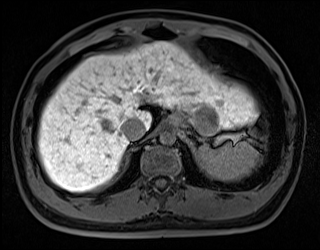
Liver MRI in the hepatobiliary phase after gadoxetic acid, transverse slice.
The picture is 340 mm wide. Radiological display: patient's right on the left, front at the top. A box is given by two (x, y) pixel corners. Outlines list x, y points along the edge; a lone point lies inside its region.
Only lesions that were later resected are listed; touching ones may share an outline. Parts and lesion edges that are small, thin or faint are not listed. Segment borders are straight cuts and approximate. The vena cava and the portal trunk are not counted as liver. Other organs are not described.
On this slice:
- Liver: outline (157, 41) (177, 45) (209, 74) (244, 89) (257, 117) (245, 126) (204, 136) (184, 111) (145, 99) (137, 108) (151, 114) (150, 125) (147, 129) (132, 116) (121, 124) (128, 142) (108, 179) (85, 190) (55, 182) (41, 157) (39, 131) (57, 87) (89, 57)
- Spleen: (198, 141)-(259, 178)
- Hepatic lesion: (193, 104)-(218, 136); lying in S2; 36 mm across on this slice; hypointense relative to the liver